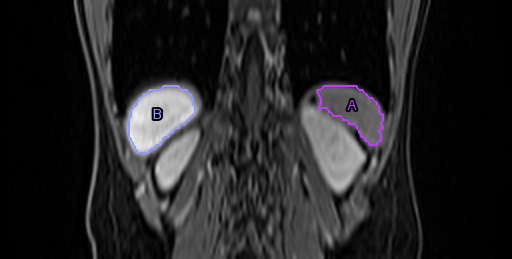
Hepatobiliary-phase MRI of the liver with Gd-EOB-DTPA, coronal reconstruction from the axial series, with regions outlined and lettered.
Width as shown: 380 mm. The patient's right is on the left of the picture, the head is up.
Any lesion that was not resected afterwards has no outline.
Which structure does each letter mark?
A: spleen
B: liver